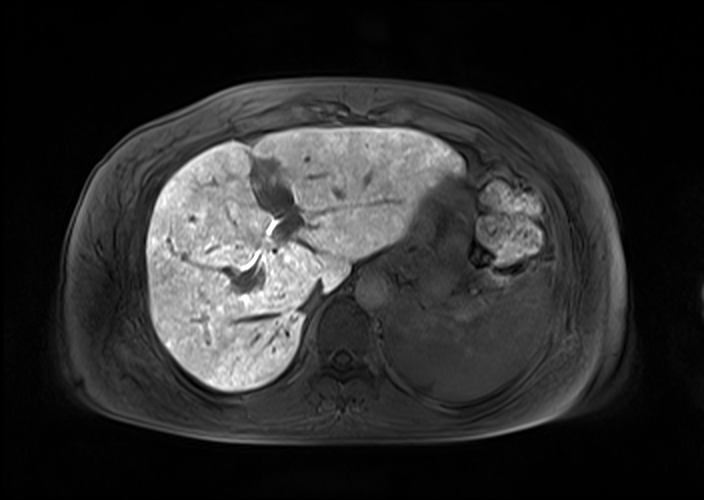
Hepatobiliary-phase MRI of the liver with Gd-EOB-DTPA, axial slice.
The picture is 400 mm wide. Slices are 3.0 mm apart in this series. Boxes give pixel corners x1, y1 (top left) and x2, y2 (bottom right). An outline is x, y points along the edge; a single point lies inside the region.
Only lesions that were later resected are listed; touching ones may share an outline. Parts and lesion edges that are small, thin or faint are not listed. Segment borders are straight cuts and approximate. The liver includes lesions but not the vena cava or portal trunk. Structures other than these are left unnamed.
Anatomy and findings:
- Liver: outline 346,126 407,128 443,140 461,156 463,173 450,173 413,210 399,243 352,261 347,277 327,295 317,278 313,291 297,308 303,312 299,343 281,373 247,389 218,389 202,383 170,355 148,315 146,232 158,192 188,160 220,142 249,144 268,132
- Spleen: outline 536,274 545,276 547,282 543,325 539,326 535,349 509,377 479,393 454,393 438,389 435,383 416,381 400,365 398,344 406,336 463,342 506,294
No lesion that was later resected is cut by this slice.